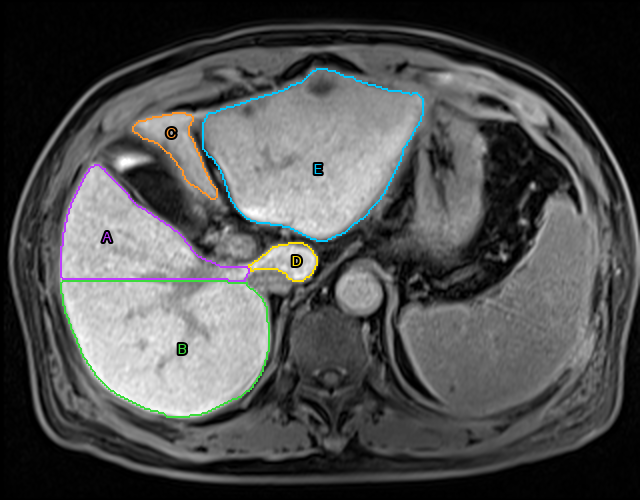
Hepatobiliary-phase MRI of the liver with Gd-EOB-DTPA, axial slice, with regions outlined and lettered.
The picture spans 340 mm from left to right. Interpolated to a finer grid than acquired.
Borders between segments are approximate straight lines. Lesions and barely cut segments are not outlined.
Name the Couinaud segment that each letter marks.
A: Couinaud segment V
B: Couinaud segment VI
C: Couinaud segment IV
D: Couinaud segment I
E: Couinaud segment III